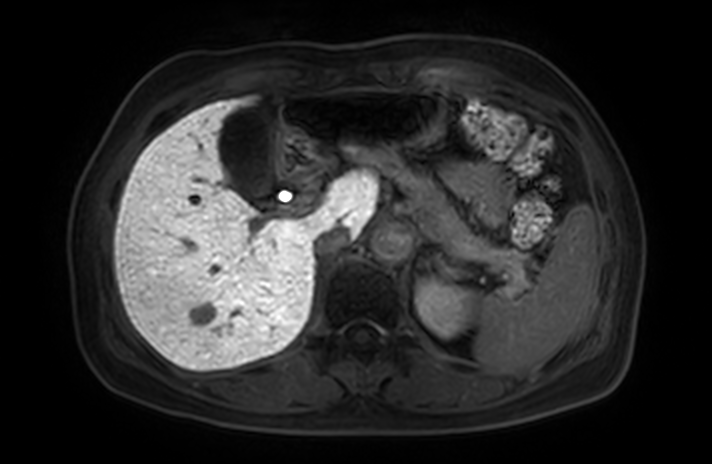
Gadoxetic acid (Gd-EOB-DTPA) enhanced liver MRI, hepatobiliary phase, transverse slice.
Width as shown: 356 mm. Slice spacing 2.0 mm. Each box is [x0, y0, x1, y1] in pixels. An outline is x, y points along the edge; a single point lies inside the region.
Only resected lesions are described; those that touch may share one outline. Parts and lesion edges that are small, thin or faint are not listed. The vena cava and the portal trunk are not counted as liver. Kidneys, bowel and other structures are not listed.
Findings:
- Liver: outline 230,100 239,103 221,118 217,157 225,187 253,210 250,230 309,218 332,182 350,172 369,172 377,197 359,233 338,223 315,236 309,311 287,345 239,365 192,369 160,353 130,319 114,236 140,154 192,112
- Spleen: outline 578,206 589,208 591,223 595,224 593,291 581,321 559,349 537,363 511,369 484,363 476,353 482,302 490,296 525,294 535,288 538,278 548,269 556,234 560,233 566,214
- Hepatic lesion: [188, 302, 217, 327]; 16 mm across on this slice; hypointense to the surrounding liver